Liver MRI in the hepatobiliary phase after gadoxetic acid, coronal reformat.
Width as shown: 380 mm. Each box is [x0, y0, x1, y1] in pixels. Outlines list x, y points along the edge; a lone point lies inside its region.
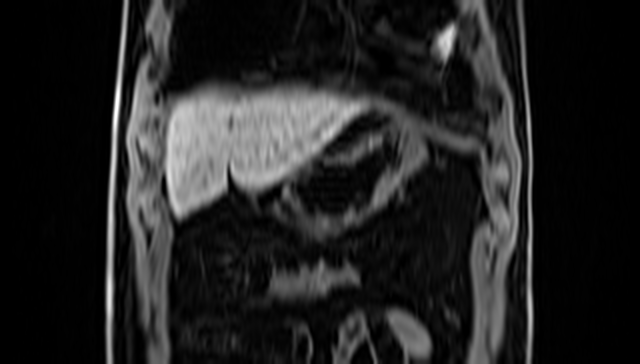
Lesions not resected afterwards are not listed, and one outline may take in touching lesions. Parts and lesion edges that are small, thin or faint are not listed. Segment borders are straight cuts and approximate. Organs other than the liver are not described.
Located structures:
- Segment II: outline 285,91 328,91 331,96 348,96 351,101 366,101 367,104 322,146 251,146 250,142 260,135 268,119 274,96 282,96
- Segment III: outline 249,146 319,147 319,150 270,186 249,191 234,180 230,165 238,153
- Segment IV: outline 197,91 222,91 225,96 273,96 273,104 259,135 229,163 225,190 212,201 195,206 192,211 175,211 166,175 168,127 178,102 185,96 194,96
This slice passes through no resected lesion.